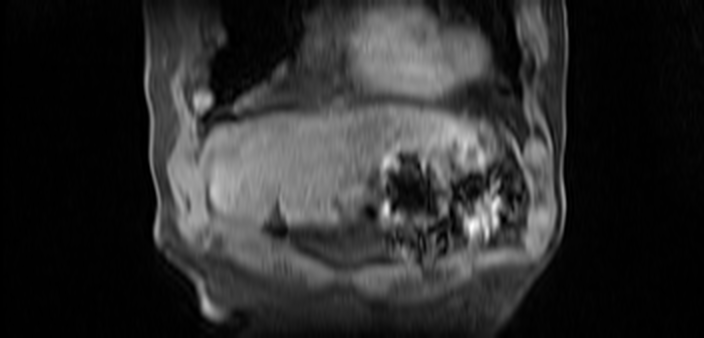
Gadoxetic acid (Gd-EOB-DTPA) enhanced liver MRI, hepatobiliary phase, coronal reformatted image.
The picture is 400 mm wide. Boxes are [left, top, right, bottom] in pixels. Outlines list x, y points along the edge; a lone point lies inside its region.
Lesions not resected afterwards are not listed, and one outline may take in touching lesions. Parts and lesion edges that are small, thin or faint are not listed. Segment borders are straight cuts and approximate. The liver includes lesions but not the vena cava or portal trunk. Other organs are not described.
The liver is seen at [212, 106, 461, 221].
No resected lesion lies on this slice.